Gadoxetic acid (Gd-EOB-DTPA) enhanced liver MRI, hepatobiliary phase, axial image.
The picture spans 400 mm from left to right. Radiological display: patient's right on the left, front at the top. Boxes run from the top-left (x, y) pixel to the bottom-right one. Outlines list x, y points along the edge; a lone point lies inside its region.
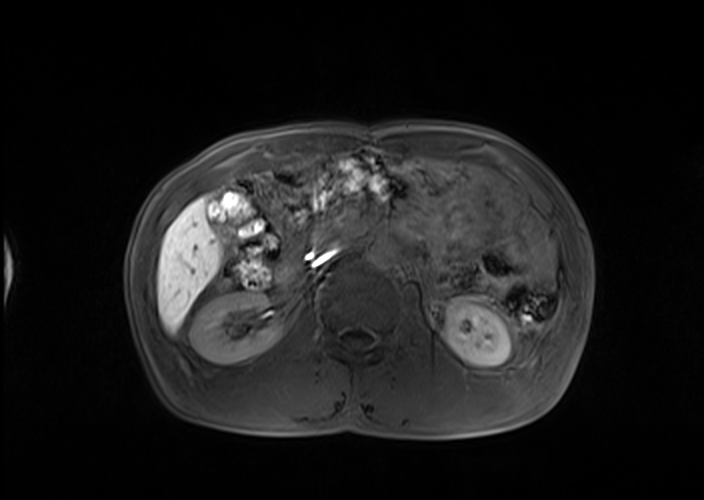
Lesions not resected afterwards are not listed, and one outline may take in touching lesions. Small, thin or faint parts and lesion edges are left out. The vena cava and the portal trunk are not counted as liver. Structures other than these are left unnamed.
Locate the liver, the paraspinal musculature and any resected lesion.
Liver: (156, 194) to (219, 335). The right paraspinal musculature occupies (204, 362) to (347, 423). Left paraspinal musculature: (360, 362) to (503, 425).